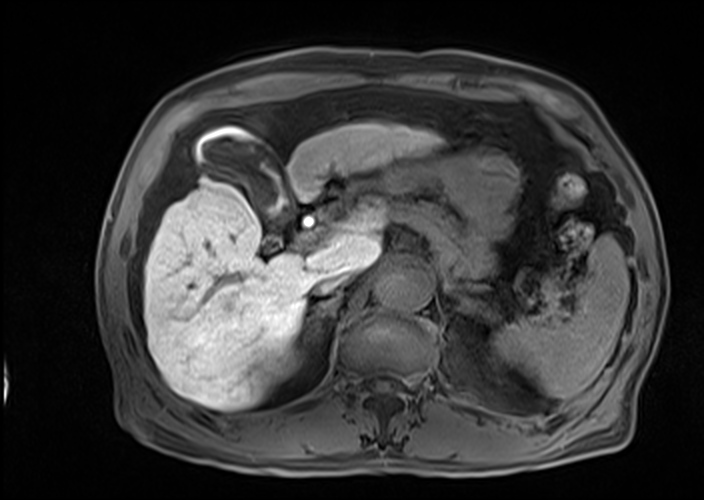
Preoperative liver MRI, hepatobiliary phase (gadoxetate), transverse slice.
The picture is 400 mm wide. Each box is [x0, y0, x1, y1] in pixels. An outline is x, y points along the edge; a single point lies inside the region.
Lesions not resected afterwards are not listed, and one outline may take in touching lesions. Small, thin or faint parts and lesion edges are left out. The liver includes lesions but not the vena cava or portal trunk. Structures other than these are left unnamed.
{"liver": "outline 202,180 227,184 247,202 261,228 257,257 262,262 280,254 293,254 307,262 308,256 327,248 344,230 377,234 381,244 381,253 367,267 322,277 309,286 303,294 297,329 267,374 259,399 235,409 210,407 174,391 148,347 144,317 148,256 166,210 197,190 and outline 352,124 403,126 427,132 437,138 437,143 419,153 396,155 367,169 338,171 330,167 323,189 313,199 302,201 296,195 288,173 288,164 296,157 296,150 316,136", "spleen": "outline 602,240 613,242 623,260 623,307 613,339 595,373 579,389 563,397 550,395 516,353 514,334 530,324 565,322 576,311 592,275 594,248"}